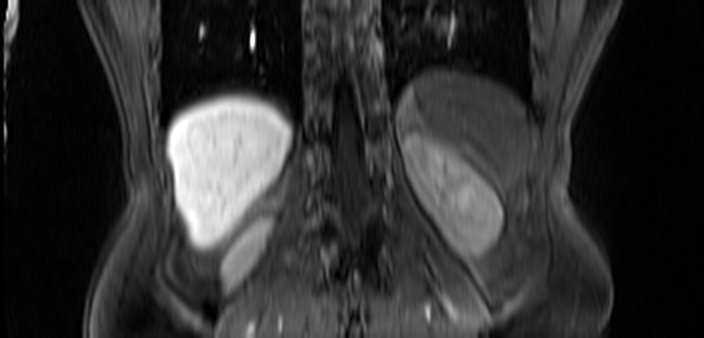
Preoperative liver MRI, hepatobiliary phase (gadoxetate), coronal reformatted image.
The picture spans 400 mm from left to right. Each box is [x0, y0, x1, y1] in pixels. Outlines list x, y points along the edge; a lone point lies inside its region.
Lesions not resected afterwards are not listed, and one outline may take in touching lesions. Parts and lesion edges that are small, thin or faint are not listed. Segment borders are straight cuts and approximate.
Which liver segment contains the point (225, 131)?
Segment VII (right posterior section, superior).
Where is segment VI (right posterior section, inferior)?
Outline 172,164 281,164 281,167 277,178 249,202 249,209 233,223 225,236 201,247 188,236 186,217 178,209.
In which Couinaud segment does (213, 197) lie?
Segment VI (right posterior section, inferior).
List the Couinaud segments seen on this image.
Segments VI and VII.